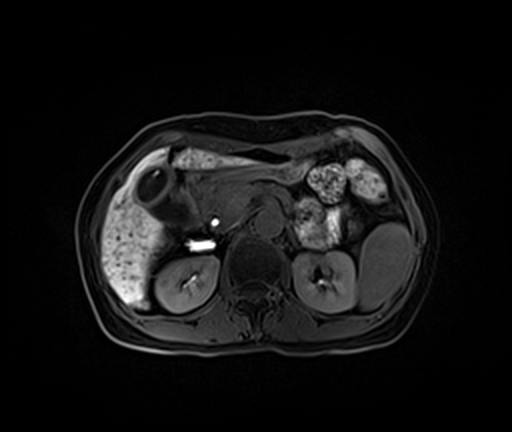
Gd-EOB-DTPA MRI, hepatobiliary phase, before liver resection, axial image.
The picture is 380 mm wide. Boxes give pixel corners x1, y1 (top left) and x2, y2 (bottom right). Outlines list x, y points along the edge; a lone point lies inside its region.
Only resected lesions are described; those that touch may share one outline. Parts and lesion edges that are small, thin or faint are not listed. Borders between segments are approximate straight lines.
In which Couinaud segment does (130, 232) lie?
Couinaud segment V.
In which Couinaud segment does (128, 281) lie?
Couinaud segment VI.
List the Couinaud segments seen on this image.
Couinaud segments III, IV, V and VI.